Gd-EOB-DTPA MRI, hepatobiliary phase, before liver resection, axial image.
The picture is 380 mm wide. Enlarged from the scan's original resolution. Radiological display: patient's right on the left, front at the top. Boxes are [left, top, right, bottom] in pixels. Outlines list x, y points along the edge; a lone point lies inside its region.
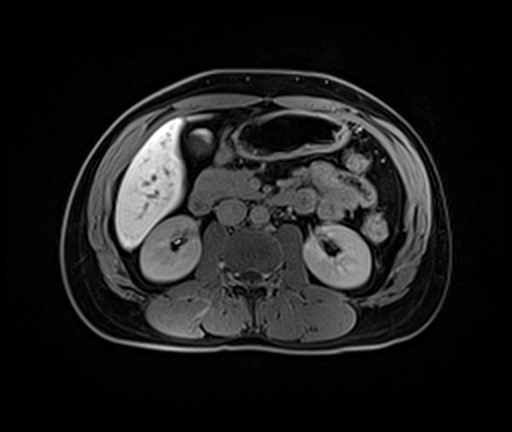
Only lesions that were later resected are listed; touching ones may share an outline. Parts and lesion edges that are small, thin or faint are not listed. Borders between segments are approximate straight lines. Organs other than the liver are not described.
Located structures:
- Segment V: [122, 120, 181, 187]
- Segment VI: [116, 184, 179, 247]
No resected lesion lies on this slice.